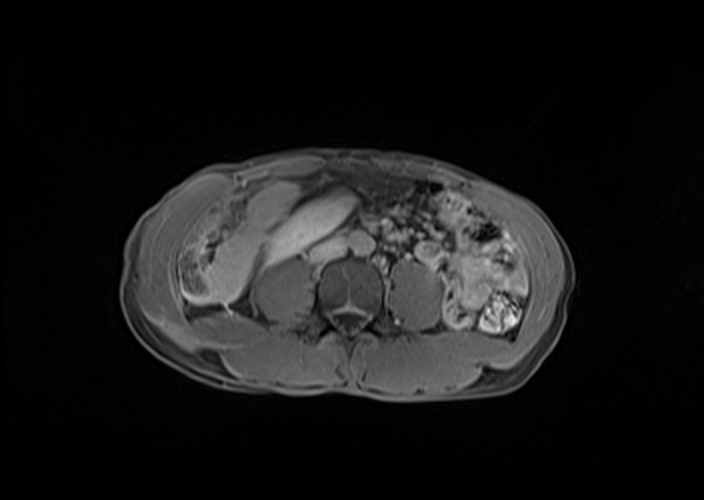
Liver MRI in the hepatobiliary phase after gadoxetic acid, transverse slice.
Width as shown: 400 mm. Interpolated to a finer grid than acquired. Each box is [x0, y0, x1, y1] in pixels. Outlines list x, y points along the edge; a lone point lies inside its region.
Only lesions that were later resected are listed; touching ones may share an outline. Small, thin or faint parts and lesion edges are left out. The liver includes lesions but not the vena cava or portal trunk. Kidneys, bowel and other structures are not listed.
The liver lies at outline 326,196 357,197 343,221 333,231 324,235 321,241 317,243 312,241 307,247 292,255 283,263 264,269 262,264 266,259 266,254 274,238 288,223 288,220 304,206 309,206 314,203 314,200.